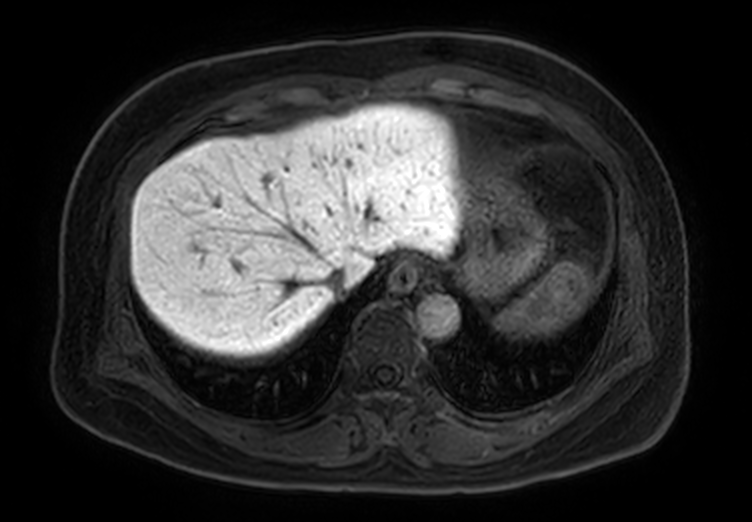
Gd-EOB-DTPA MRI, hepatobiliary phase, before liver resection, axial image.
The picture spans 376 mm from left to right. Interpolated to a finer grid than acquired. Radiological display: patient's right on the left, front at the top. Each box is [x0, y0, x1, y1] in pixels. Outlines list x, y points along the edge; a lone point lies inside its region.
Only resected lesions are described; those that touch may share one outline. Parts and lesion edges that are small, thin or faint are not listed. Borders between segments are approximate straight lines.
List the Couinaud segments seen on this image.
Segments I, II, IV, VII and VIII.
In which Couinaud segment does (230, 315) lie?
Segment VII.
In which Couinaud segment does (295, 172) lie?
Segment IV.
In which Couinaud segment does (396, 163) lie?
Segment II.